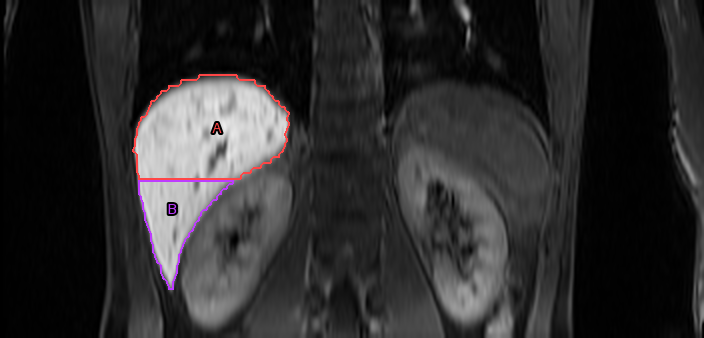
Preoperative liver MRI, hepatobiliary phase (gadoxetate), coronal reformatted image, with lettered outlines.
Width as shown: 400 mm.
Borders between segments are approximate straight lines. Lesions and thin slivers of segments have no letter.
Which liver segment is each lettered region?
A: S7
B: S6